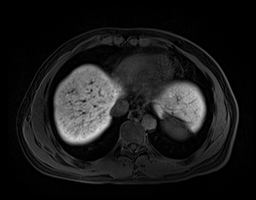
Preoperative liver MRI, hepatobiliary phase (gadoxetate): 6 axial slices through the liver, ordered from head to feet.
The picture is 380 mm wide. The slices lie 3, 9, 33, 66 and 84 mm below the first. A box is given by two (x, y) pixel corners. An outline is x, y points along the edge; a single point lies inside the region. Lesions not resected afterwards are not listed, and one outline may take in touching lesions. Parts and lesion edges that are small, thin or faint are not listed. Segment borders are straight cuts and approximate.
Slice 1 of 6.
Cuts S2, S4, S7 and S8.
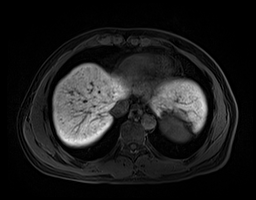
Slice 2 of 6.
Cuts S2, S4, S7 and S8. Lesion at (133, 81)-(151, 99), lying in S2, longest diameter 29 mm here, darker than the surrounding parenchyma.
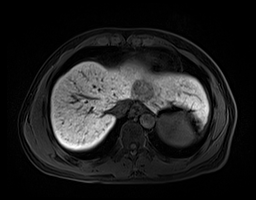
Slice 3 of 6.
Cuts S2, S4, S7 and S8. Lesion at (131, 79)-(153, 101), lying in S2, longest diameter 36 mm here, darker than the surrounding parenchyma.
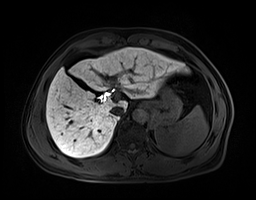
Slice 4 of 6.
Cuts S1, S3, S4, S7 and S8.
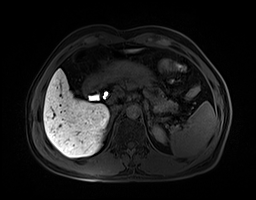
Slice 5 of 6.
Cuts S5 and S6.
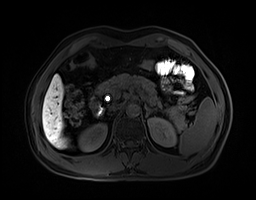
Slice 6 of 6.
Cuts S5 and S6.
Overall: lesion in S2, up to 38 mm across; later resected. Pathology after resection: hepatocellular carcinoma. Pathology of the surrounding liver: fibrosis or cirrhosis.